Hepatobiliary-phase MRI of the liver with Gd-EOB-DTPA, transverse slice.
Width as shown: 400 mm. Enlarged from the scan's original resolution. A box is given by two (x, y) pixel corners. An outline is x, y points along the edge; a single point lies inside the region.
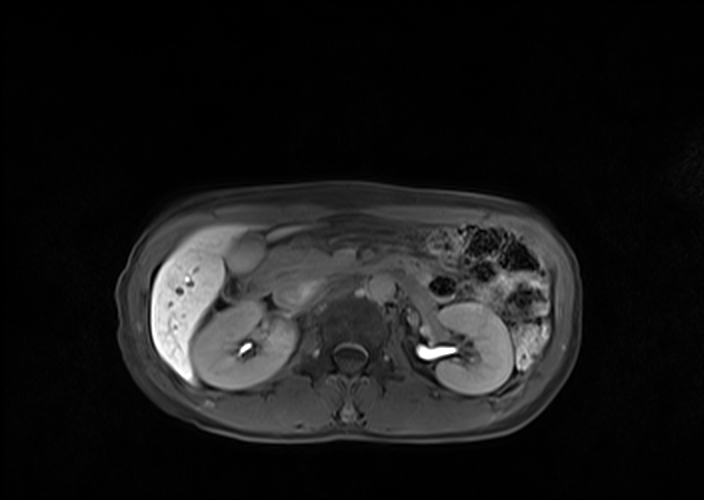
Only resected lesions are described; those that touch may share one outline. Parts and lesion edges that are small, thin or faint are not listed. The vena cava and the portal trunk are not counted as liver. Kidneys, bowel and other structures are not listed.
The liver occupies outline (222, 226) (249, 227) (240, 231) (229, 244) (223, 258) (223, 285) (193, 326) (187, 359) (195, 381) (184, 381) (154, 345) (152, 288) (162, 266) (190, 236). The right paraspinal musculature lies at (212, 378)-(339, 427). The left paraspinal musculature lies at (354, 384)-(489, 431).